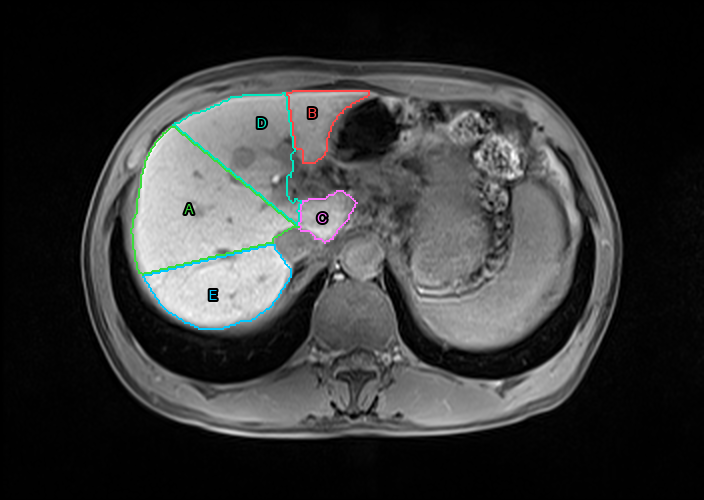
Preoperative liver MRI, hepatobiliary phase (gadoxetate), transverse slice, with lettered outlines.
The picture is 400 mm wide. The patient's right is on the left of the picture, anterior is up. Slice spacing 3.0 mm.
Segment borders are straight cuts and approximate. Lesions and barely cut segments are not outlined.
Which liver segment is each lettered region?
A: segment VIII
B: segment III
C: segment I
D: segment IV
E: segment VII